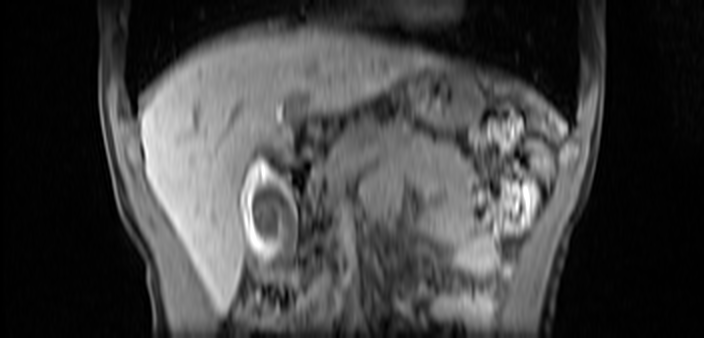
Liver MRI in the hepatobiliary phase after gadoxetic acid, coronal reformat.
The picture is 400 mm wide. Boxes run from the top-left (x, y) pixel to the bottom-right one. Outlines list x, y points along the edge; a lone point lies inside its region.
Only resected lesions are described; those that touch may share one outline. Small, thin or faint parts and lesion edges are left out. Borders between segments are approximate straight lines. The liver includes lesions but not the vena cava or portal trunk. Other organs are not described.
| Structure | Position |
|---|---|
| liver | outline 243,26 262,26 265,32 334,32 354,37 357,48 411,48 424,53 425,61 413,62 380,94 355,99 342,110 303,110 291,122 290,147 265,147 241,165 233,199 243,228 243,257 235,294 228,305 215,305 148,178 140,117 144,96 157,79 198,48 |